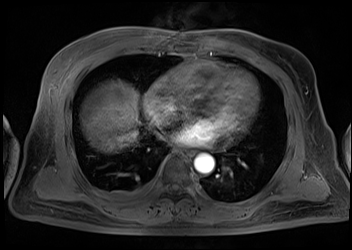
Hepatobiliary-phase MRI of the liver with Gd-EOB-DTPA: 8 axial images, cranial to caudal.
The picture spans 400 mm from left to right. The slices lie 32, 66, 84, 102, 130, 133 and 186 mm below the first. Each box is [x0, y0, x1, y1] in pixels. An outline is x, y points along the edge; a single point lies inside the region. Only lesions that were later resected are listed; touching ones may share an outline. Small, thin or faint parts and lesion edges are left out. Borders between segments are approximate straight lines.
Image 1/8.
Cuts segment 7.
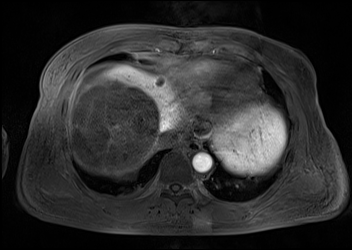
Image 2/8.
Cuts the liver. Lesion at [71, 78, 160, 173], longest diameter 114 mm here, darker than the surrounding parenchyma.
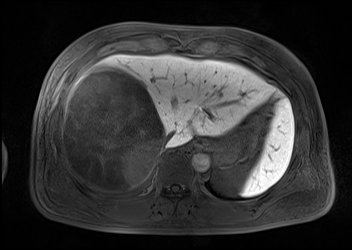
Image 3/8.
Cuts the liver. Lesion at [62, 66, 165, 192], 146 mm across on this slice, hypointense relative to the liver.
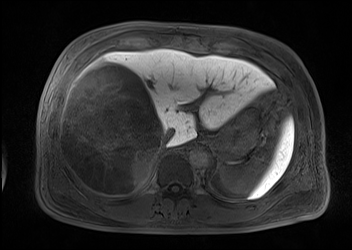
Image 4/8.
Cuts the liver. Lesion at [60, 62, 164, 197], 155 mm across on this slice, hypointense to the surrounding liver.
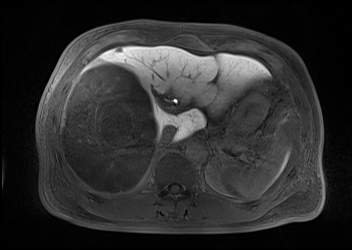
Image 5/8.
Cuts the liver. Lesion at [59, 62, 160, 195], 154 mm across on this slice, hypointense to the surrounding liver.
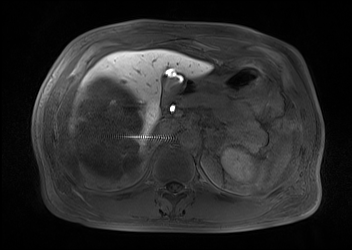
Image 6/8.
Cuts the liver. Lesion at [68, 72, 146, 187], longest diameter 134 mm here, hypointense relative to the liver.
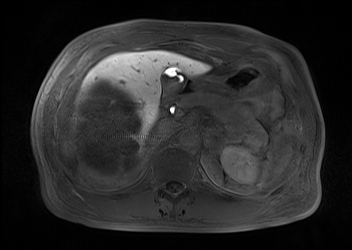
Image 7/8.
Cuts the liver. Lesion at [73, 76, 143, 184], 126 mm across on this slice, darker than the surrounding parenchyma.
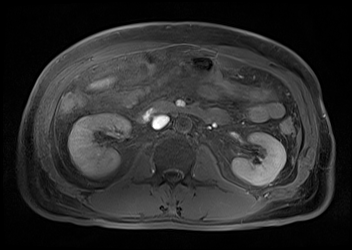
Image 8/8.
Cuts segment 6.
Overall: lesion, up to 156 mm across; later resected. Pathology after resection: hepatocellular carcinoma.